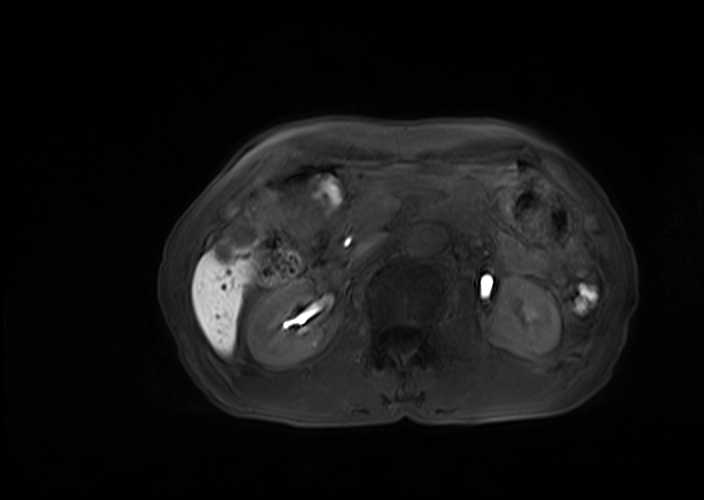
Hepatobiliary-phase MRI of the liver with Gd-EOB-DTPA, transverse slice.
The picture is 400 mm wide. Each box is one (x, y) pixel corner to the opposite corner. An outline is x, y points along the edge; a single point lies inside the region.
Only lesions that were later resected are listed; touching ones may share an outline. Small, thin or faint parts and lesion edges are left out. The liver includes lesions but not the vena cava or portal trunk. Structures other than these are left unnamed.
The liver is seen at (194, 220) to (259, 355). The right paraspinal muscle group (erector spinae) is seen at (325, 388). The left paraspinal muscle group (erector spinae) is seen at (404, 362) to (541, 411). The lesion is seen at (216, 220) to (259, 263), 29 mm across on this slice, darker than the surrounding parenchyma.